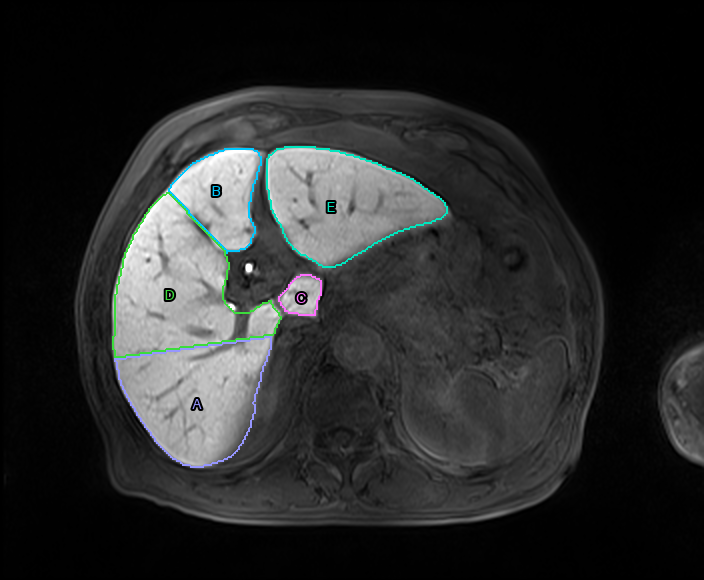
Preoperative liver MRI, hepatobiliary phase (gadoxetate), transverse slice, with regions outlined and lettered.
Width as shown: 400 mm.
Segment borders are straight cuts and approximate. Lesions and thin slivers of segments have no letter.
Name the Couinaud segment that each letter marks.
A: segment VI (right posterior section, inferior)
B: segment IV (left medial section)
C: segment I (caudate lobe)
D: segment V (right anterior section, inferior)
E: segment III (left lateral section, inferior)